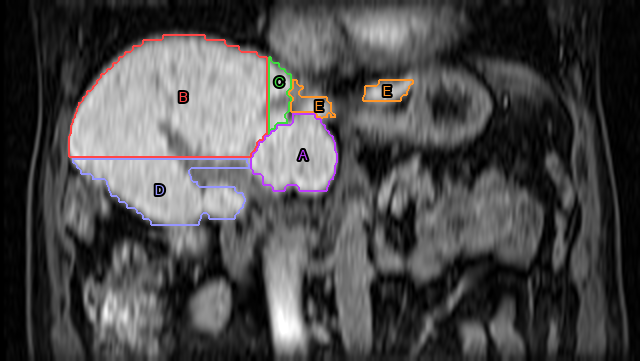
Liver MRI in the hepatobiliary phase after gadoxetic acid, coronal reformat, with regions outlined and lettered.
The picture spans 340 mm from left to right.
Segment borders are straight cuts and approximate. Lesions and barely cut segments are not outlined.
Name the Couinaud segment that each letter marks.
A: S1
B: S8
C: S4
D: S5
E: S2